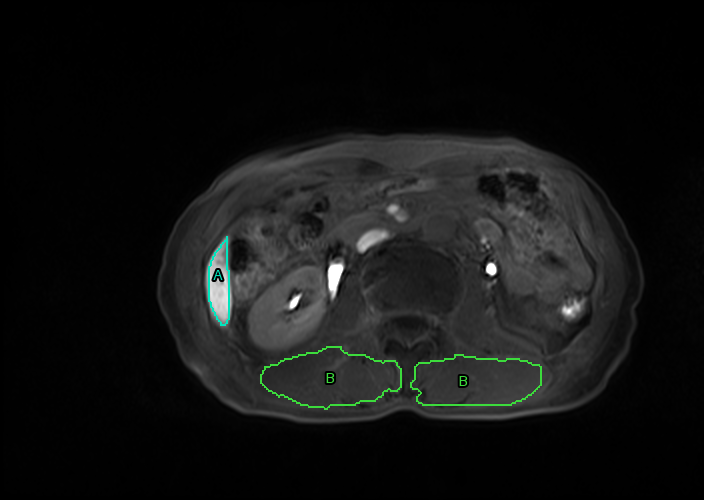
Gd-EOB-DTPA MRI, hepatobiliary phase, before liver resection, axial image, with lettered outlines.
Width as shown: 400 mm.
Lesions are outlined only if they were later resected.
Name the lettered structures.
A: liver
B: paraspinal musculature